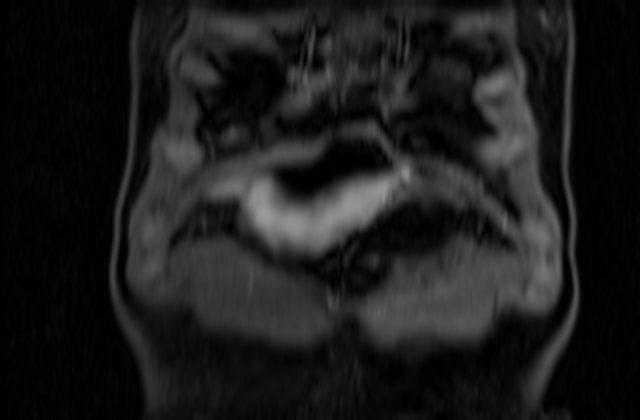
Liver MRI in the hepatobiliary phase after gadoxetic acid, coronal reformat.
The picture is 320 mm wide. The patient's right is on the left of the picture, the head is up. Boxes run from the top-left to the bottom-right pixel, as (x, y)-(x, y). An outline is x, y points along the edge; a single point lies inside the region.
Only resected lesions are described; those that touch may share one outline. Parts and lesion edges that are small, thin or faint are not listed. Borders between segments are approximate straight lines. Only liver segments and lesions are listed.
Segment 3 is seen at (232, 168)-(409, 258).
This slice passes through no resected lesion.